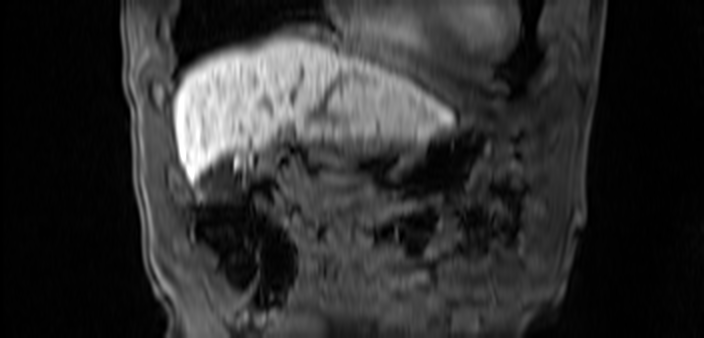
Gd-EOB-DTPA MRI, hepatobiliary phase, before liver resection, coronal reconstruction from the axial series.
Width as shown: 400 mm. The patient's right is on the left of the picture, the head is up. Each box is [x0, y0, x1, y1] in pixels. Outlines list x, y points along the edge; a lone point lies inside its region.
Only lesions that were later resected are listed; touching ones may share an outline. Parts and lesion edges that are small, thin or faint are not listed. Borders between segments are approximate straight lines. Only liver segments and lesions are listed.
Segment II is seen at outline 342,58 364,58 367,63 382,63 391,74 406,74 415,85 428,90 455,115 312,115 322,104 328,85 333,84 342,72. Segment III lies at outline 309,116 455,116 455,125 450,131 441,131 432,142 354,142 352,147 309,147 307,142 299,142 294,135 298,122 307,121. Segment IV lies at outline 285,37 340,53 341,72 307,120 285,128 282,142 260,152 225,152 208,168 212,143 198,135 188,104 188,91 208,72 200,64 212,63 218,48. Segment V: outline 176,132 197,132 205,143 211,143 207,168 197,175 196,184 186,178 176,151. Segment VIII: outline 207,53 215,53 213,61 199,64 199,67 207,72 199,73 199,83 193,83 187,91 187,104 191,107 197,131 175,131 172,96 180,83 180,75 186,72 191,63 196,63.
This slice passes through no resected lesion.